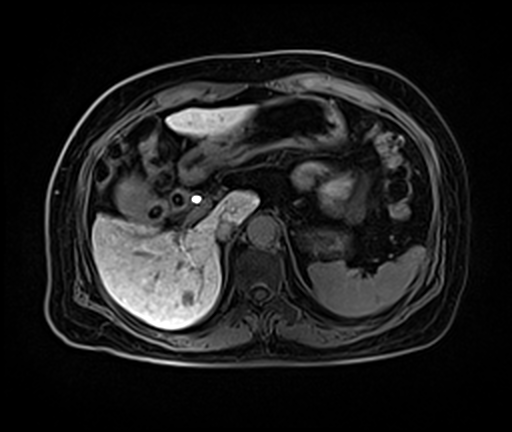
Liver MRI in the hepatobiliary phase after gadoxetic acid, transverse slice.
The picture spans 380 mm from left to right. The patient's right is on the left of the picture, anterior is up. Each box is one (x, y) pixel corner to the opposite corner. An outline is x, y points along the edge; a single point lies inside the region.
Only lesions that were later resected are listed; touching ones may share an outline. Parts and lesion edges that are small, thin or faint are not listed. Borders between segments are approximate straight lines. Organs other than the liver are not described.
On this slice:
- Segment I: outline 234,190 241,190 242,192 251,192 252,194 255,194 257,196 257,205 255,206 255,209 239,223 220,221 217,225 214,225 208,219 210,212 230,192 233,192
- Segment III: outline 234,106 251,106 251,111 231,129 217,135 182,133 170,127 166,121 168,116 188,108
- Segment V: outline 98,216 109,216 151,226 160,232 171,232 176,238 183,236 206,218 215,229 211,243 102,277 92,247 92,228
- Segment VI: outline 212,242 217,246 221,274 219,291 213,305 189,325 168,329 148,323 120,305 102,281 106,276 113,276